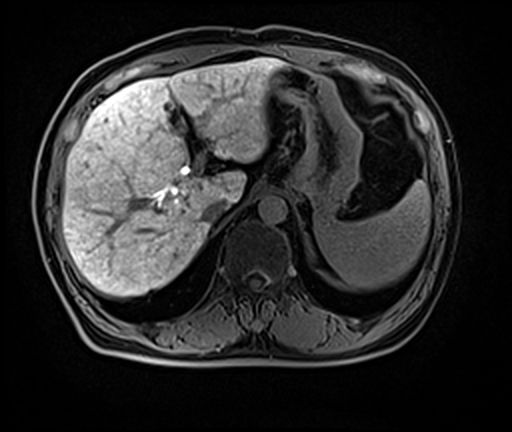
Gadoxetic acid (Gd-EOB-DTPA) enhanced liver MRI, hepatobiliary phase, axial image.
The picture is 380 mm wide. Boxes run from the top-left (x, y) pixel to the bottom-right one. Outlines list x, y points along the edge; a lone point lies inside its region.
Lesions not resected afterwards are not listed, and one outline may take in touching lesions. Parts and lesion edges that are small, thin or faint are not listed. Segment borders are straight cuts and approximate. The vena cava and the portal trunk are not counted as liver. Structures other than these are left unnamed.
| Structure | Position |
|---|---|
| liver | (64, 58) to (281, 295) |
| spleen | (314, 182) to (429, 285) |
No lesion that was later resected is cut by this slice.